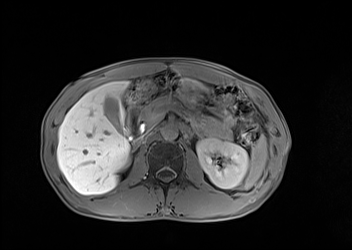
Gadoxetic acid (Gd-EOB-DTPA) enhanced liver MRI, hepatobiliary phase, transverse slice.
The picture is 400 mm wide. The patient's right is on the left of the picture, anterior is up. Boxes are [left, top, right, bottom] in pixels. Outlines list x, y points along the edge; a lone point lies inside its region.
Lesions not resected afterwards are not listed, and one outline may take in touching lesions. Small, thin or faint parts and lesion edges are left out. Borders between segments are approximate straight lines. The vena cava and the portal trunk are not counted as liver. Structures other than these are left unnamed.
{"liver": "outline 111,82 127,83 125,88 119,94 104,98 102,109 104,115 117,132 126,140 128,151 124,162 115,173 116,182 111,189 101,193 84,194 79,192 70,183 60,168 57,155 59,130 67,113 85,94", "spleen": "outline 262,134 264,135 267,142 266,160 264,161 264,165 262,167 262,169 260,170 254,183 247,189 245,183 248,179 248,175 251,169 252,150 253,147 256,145 257,140", "right paraspinal musculature": "outline 137,187 162,191 164,194 164,205 159,205 154,213 149,212 147,216 140,217 105,215 95,210 94,202 103,201 110,196 131,191", "left paraspinal musculature": "outline 185,187 191,187 209,195 223,195 229,197 234,206 228,209 227,211 213,216 184,216 175,211 176,209 171,205 169,197 172,190 184,190"}
No resected lesion lies on this slice.